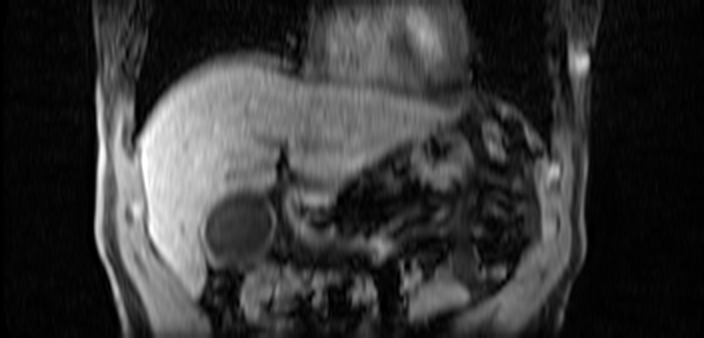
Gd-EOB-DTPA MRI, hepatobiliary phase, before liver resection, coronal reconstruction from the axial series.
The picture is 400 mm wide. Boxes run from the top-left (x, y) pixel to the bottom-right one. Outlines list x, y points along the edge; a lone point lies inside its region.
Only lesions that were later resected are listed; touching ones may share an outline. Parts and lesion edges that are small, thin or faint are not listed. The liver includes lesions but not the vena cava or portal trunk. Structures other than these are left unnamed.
On this slice:
- Liver: outline 217,53 276,53 285,61 265,67 285,79 302,79 305,85 367,85 389,95 412,95 455,114 342,179 299,173 284,142 272,184 225,194 207,212 199,233 205,278 191,300 188,286 150,236 142,133 174,85